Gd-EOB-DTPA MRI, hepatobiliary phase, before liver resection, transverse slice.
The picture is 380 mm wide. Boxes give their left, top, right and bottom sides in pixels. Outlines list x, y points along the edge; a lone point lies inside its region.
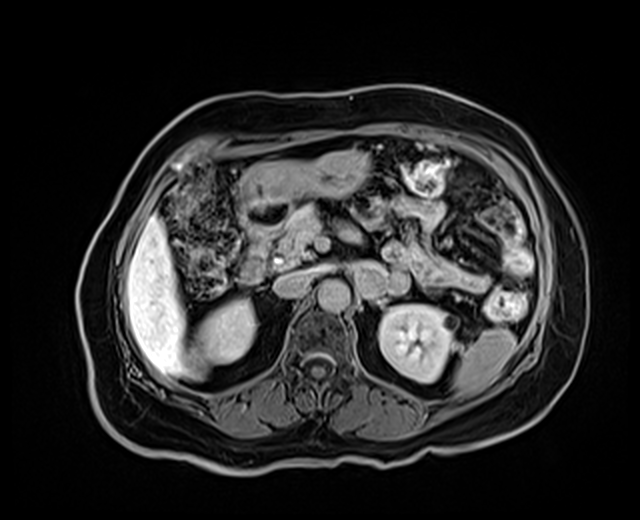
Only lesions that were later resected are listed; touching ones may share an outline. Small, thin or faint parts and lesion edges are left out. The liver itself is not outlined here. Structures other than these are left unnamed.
The spleen lies at left=456, top=332, right=513, bottom=389. The right back muscle group (paraspinal) lies at left=212, top=382, right=311, bottom=435. Left back muscle group (paraspinal): left=326, top=388, right=425, bottom=439.